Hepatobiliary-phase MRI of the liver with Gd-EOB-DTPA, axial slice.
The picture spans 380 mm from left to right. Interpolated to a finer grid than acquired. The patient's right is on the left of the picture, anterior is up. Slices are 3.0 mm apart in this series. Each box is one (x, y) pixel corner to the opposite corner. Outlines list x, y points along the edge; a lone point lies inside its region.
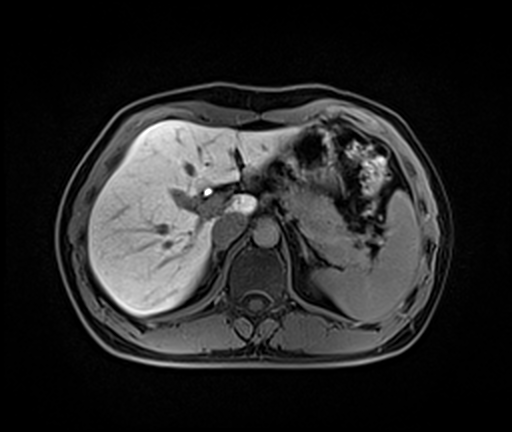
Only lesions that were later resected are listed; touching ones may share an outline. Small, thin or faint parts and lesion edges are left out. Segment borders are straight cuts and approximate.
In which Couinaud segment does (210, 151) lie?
Segment 4.
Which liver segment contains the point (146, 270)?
Segment 6.
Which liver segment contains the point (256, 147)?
Segment 3.
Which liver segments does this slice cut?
Segments 1, 3, 4, 5 and 6.